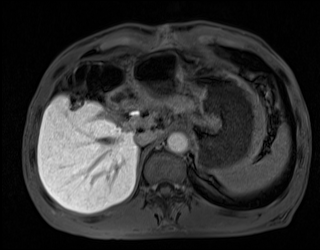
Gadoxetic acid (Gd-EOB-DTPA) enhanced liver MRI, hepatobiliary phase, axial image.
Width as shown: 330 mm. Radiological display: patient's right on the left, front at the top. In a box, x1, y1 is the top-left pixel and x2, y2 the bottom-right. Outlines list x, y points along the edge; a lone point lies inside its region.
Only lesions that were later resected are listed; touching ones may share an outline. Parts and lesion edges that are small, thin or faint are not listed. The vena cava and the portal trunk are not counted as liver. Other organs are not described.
The liver occupies x1=37 y1=93 x2=139 y2=213. The spleen occupies outline 283,124 288,129 289,150 286,164 278,176 263,186 252,190 236,191 226,187 217,177 217,175 219,173 240,172 259,162 266,156 271,156 272,147 277,138 277,132.